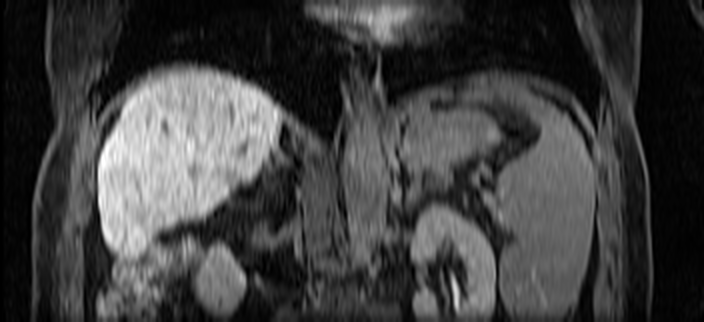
Gadoxetic acid (Gd-EOB-DTPA) enhanced liver MRI, hepatobiliary phase, coronal reformat.
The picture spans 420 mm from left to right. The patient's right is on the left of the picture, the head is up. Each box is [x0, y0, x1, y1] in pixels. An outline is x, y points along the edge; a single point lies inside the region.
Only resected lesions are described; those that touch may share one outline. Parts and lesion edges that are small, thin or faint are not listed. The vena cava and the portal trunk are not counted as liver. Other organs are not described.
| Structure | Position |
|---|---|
| liver | [98, 70, 281, 256] |
| spleen | outline 494,81 517,81 555,106 583,142 593,182 589,235 577,295 559,321 518,321 504,295 504,262 518,232 502,209 502,177 538,144 540,132 519,105 472,94 |
No resected lesion lies on this slice.